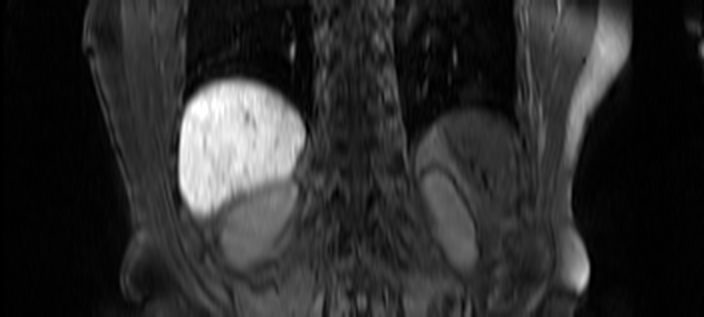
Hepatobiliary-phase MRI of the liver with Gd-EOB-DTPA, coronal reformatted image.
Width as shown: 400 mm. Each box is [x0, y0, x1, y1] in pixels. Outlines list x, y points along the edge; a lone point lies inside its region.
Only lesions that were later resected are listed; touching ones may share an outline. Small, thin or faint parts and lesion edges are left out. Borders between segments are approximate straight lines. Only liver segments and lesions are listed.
Segment VI is seen at (214, 161). Segment VII is seen at (233, 104).
This slice passes through no resected lesion.